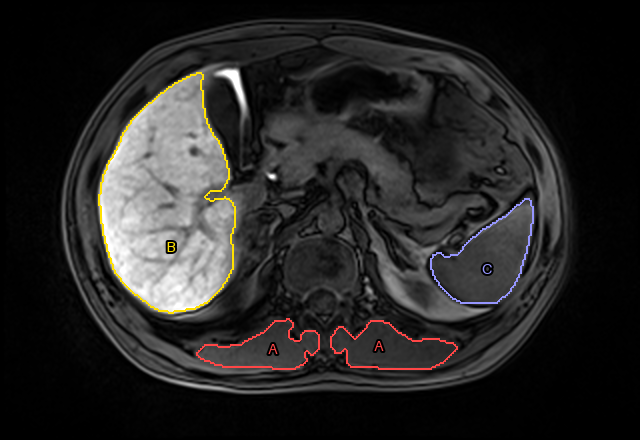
Liver MRI in the hepatobiliary phase after gadoxetic acid, transverse slice, with regions outlined and lettered.
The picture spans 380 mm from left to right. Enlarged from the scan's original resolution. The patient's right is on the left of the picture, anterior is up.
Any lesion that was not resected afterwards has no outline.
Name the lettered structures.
A: paraspinal musculature
B: liver
C: spleen